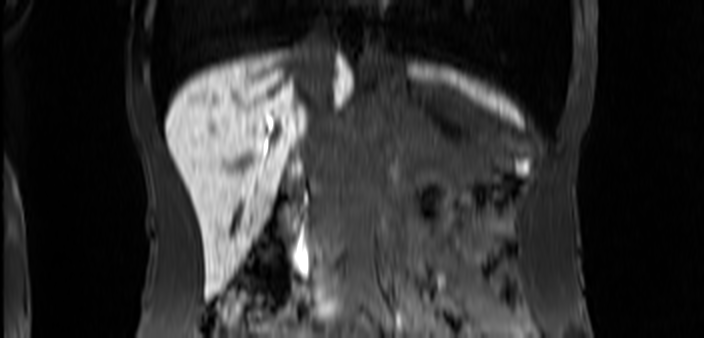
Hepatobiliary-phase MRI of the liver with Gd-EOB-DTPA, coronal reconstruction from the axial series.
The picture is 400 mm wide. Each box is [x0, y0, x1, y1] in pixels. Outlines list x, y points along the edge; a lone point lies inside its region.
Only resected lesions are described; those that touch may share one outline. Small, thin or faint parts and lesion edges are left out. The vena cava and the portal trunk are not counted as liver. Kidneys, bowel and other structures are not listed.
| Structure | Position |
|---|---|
| liver | box [164, 53, 305, 295] and box [334, 53, 353, 110] and outline 411,63 448,63 451,69 470,74 473,79 480,79 483,85 491,85 493,90 508,95 513,101 523,117 521,125 516,120 508,120 506,115 499,115 496,110 487,110 480,99 471,99 468,94 451,89 448,83 438,83 436,78 411,78 408,72 |
No lesion that was later resected is cut by this slice.